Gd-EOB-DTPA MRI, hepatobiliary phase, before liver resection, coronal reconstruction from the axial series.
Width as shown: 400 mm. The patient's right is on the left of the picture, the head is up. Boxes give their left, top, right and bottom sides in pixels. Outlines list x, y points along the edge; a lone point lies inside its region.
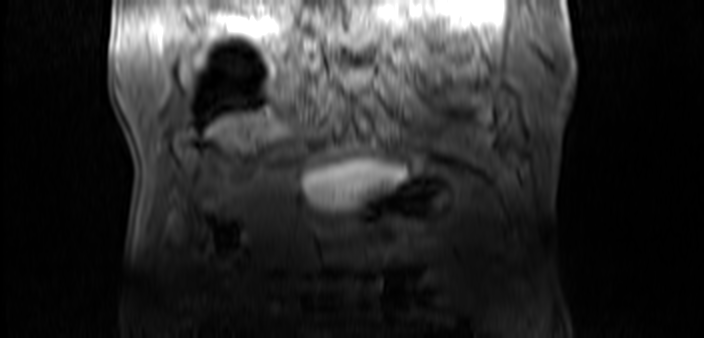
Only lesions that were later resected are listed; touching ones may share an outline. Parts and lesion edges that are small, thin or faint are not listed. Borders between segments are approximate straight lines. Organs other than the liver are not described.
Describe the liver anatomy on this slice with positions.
Segment 3 lies at outline (339, 164) (392, 164) (395, 169) (406, 169) (407, 172) (400, 184) (367, 189) (355, 202) (354, 210) (317, 210) (310, 196) (304, 194) (306, 175) (314, 174) (317, 169) (336, 169).
This slice passes through no resected lesion.